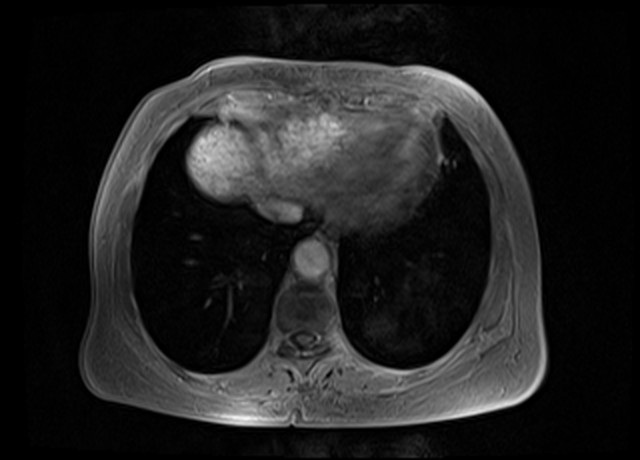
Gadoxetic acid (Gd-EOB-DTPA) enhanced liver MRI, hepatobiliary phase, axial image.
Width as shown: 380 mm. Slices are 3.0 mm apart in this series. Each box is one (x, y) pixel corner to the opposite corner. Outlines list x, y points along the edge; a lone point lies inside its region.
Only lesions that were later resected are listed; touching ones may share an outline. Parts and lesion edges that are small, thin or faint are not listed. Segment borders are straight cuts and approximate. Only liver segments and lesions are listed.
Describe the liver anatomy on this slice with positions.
Segment II: (280, 116) to (347, 173). Segment IV is seen at outline 214,128 233,130 248,144 265,140 279,152 279,171 253,187 236,187 192,159 190,152 196,140. Segment VIII is seen at outline 190,158 209,168 230,184 233,184 237,191 225,197 218,197 204,191 190,173 190,168 188,167 188,160.